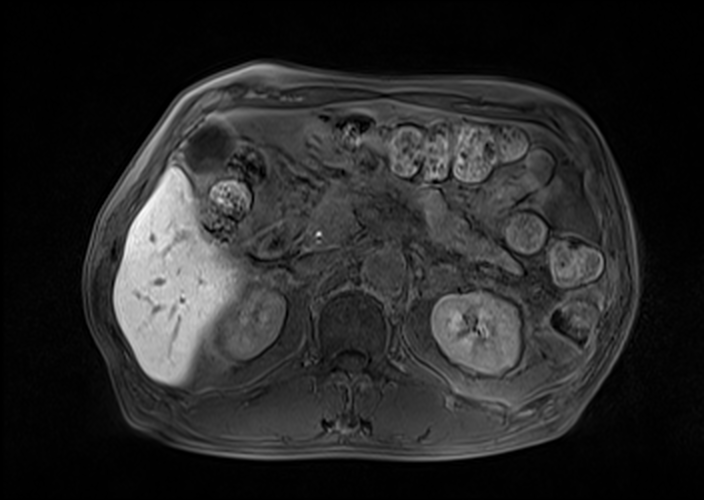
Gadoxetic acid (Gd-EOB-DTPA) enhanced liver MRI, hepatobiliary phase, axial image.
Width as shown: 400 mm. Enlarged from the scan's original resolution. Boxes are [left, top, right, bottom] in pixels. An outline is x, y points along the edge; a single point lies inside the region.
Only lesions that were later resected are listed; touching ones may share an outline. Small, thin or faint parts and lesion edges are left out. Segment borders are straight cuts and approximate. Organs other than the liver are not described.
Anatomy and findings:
- Segment V: outline 174,166 189,180 193,225 199,237 235,264 235,283 116,283 128,230 156,191 166,168
- Segment VI: outline 116,284 235,284 233,297 213,318 211,327 199,340 183,383 168,385 144,373 116,317
This slice passes through no resected lesion.